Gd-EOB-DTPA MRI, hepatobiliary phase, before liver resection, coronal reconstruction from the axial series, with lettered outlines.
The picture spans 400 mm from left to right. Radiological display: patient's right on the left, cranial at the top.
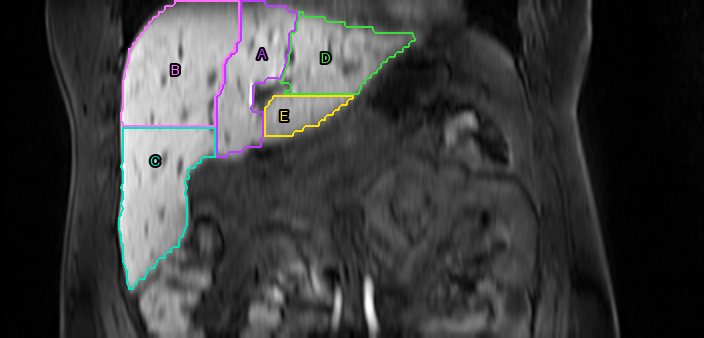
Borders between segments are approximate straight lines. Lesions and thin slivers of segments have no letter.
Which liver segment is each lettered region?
A: segment 4
B: segment 8
C: segment 5
D: segment 2
E: segment 3